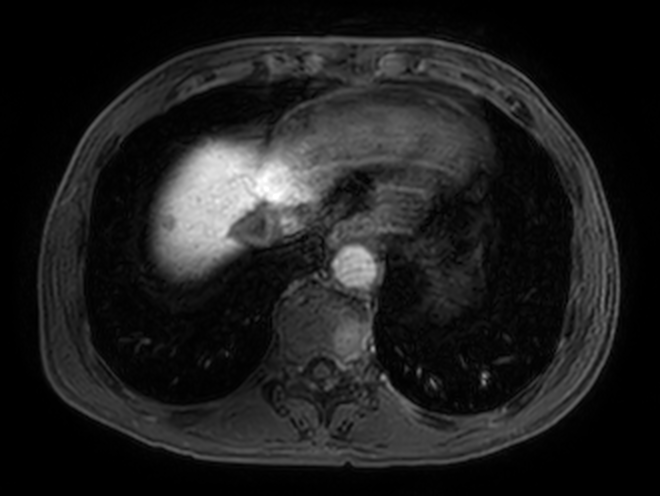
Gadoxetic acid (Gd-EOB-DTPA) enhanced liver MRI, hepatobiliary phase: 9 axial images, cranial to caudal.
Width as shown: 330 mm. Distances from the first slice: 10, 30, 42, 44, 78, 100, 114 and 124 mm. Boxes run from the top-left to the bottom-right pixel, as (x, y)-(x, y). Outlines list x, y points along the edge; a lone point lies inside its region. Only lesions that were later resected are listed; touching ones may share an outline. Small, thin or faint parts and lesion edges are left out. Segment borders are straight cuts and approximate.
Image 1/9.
Shows S2, S4, S7 and S8. Lesion 3 at (164, 216)-(177, 229), located in S8, longest diameter 7 mm here, hypointense to the surrounding liver.
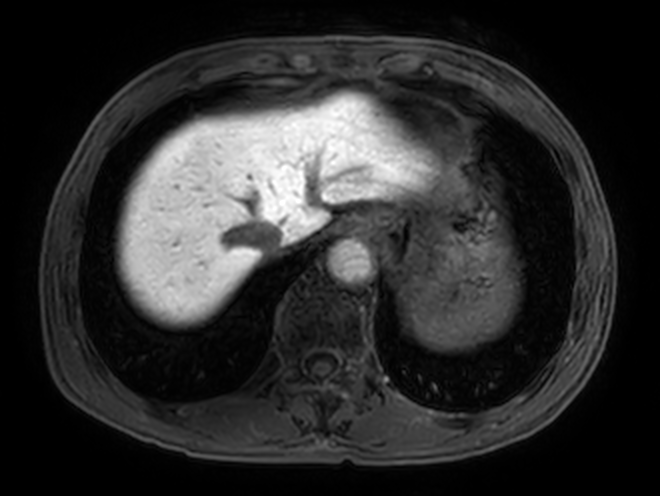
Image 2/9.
Shows S1, S2, S4, S7 and S8.
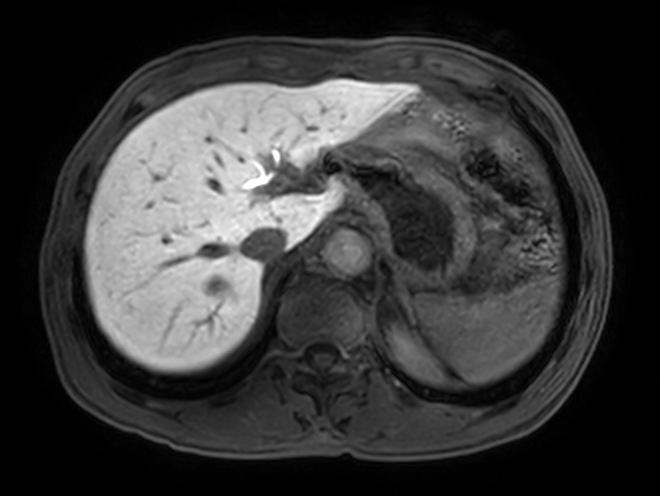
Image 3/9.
Shows S1, S2, S4, S7 and S8. Lesion 1 at (202, 276)-(229, 293), located in S7, measuring 14 mm on this slice, hypointense relative to the liver.
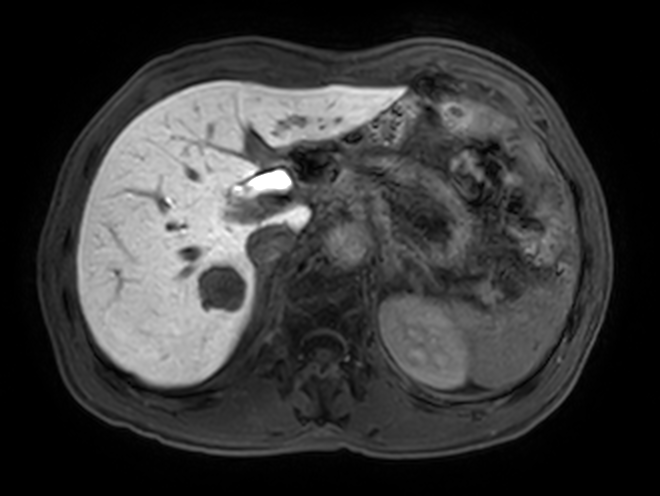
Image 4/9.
Shows S1, S3, S4, S7 and S8. Lesion 1 at (198, 264)-(247, 311), in S7, measuring 28 mm on this slice, hypointense relative to the liver.
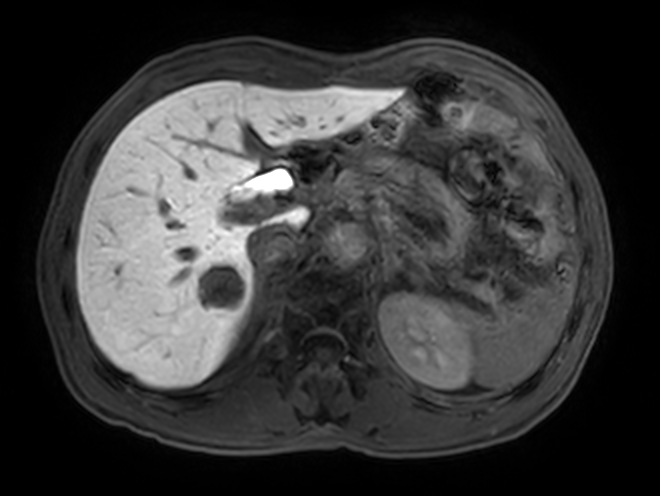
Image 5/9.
Shows S1, S3, S4, S7 and S8. Lesion 1 at (198, 264)-(245, 309), located in S7, longest diameter 25 mm here, hypointense relative to the liver.
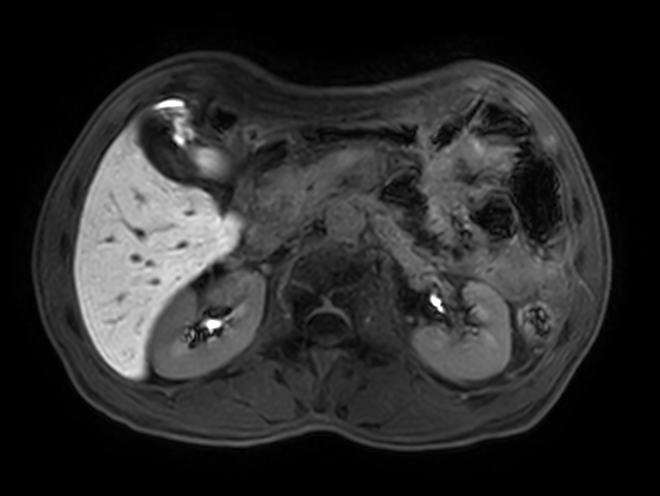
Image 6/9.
Shows S5 and S6.
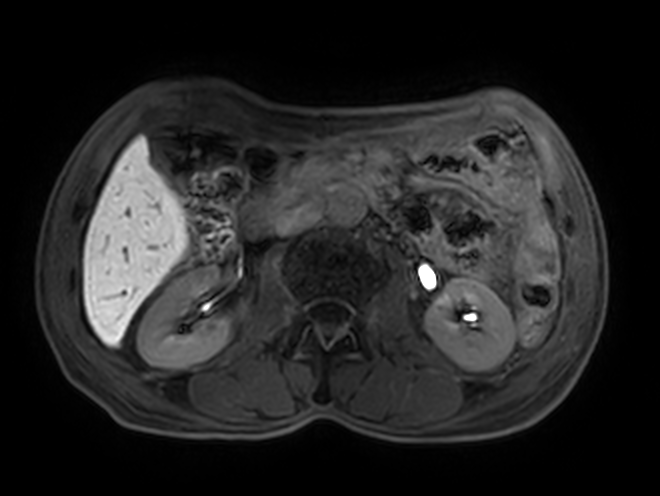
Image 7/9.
Shows S5 and S6.
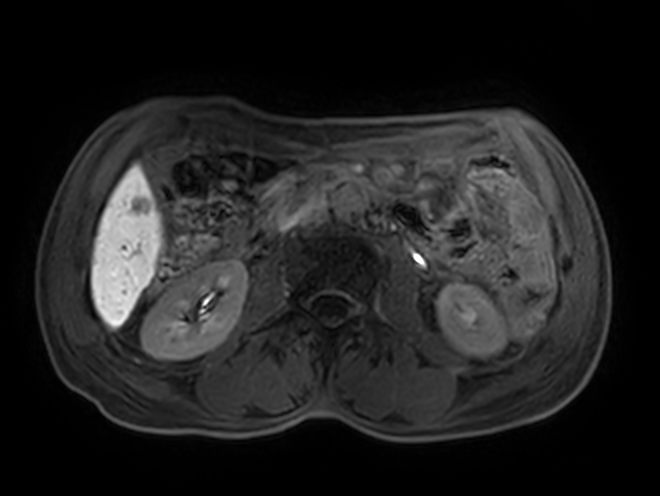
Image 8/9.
Shows the liver. Lesion 2 at (132, 196)-(151, 213), longest diameter 11 mm here, hypointense relative to the liver.
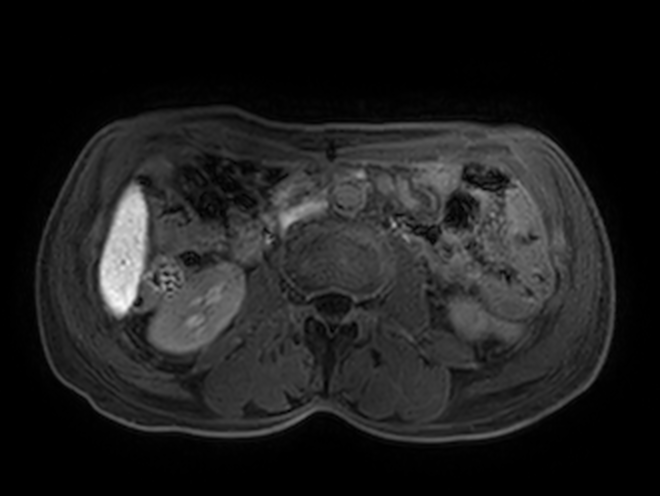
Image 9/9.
Shows the liver.
Impression: lesion 1 in S7, up to 28 mm across; lesion 2, up to 11 mm across; lesion 3 in S8, up to 7 mm across; later resected.